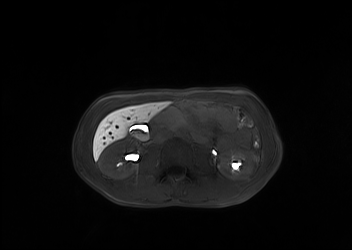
Hepatobiliary-phase MRI of the liver with Gd-EOB-DTPA, transverse slice.
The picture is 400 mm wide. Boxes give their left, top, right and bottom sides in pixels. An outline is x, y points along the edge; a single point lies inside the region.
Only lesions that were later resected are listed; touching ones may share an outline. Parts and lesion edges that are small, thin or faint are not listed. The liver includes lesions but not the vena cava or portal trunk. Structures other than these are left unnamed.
Liver: outline (166, 101) (171, 101) (172, 103) (160, 111) (150, 121) (131, 125) (126, 136) (114, 139) (108, 144) (102, 150) (96, 161) (93, 158) (93, 141) (95, 133) (102, 121) (111, 113) (136, 105). The right paraspinal muscle group is seen at (144, 189). The left paraspinal muscle group is seen at (208, 189).